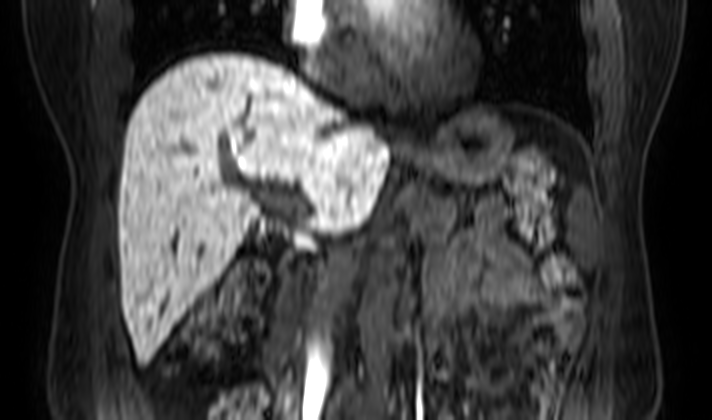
Preoperative liver MRI, hepatobiliary phase (gadoxetate), coronal reformatted image.
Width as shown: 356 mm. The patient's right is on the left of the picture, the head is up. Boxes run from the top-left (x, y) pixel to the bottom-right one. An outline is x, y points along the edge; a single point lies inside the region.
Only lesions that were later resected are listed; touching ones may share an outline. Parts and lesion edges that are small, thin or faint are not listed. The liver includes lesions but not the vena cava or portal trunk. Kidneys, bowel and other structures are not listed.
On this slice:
- Liver: outline 209,52 240,52 274,64 330,108 341,128 370,128 389,158 367,218 346,231 320,226 300,183 260,175 235,179 255,213 239,246 213,282 173,321 149,357 151,362 141,363 122,302 118,205 126,133 144,93 157,80 185,60
- Spleen: outline 575,192 584,192 589,197 597,233 596,267 583,267 574,258 568,242 568,205